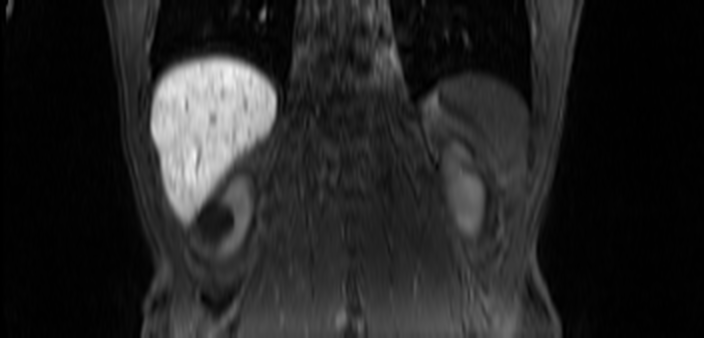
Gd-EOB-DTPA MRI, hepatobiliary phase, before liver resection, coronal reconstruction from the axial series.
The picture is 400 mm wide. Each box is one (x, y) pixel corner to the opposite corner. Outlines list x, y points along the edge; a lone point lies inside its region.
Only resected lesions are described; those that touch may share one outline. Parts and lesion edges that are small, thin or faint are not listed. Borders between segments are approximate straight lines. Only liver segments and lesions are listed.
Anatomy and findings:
- Segment VI: (194, 159)
- Segment VII: (209, 92)